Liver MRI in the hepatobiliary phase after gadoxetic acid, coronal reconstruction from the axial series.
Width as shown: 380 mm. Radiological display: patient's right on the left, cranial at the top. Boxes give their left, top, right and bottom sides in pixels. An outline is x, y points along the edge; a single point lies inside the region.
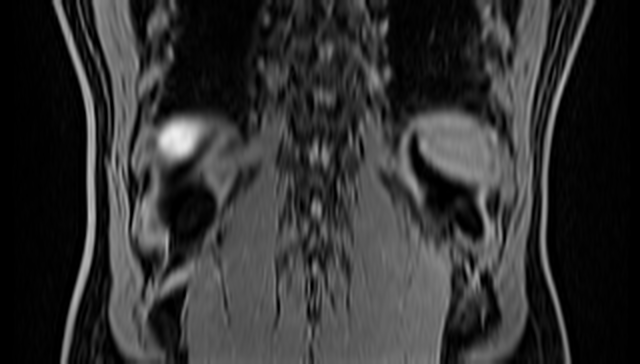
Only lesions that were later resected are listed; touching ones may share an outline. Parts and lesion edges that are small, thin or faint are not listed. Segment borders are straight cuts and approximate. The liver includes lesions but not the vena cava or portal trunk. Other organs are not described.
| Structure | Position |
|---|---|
| liver | left=162, top=121, right=195, bottom=151 |
| spleen | left=422, top=116, right=491, bottom=181 |
This slice passes through no resected lesion.